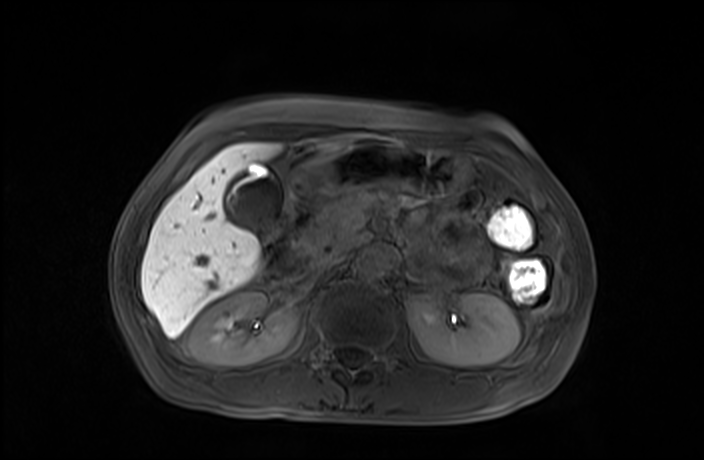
Gd-EOB-DTPA MRI, hepatobiliary phase, before liver resection, axial slice.
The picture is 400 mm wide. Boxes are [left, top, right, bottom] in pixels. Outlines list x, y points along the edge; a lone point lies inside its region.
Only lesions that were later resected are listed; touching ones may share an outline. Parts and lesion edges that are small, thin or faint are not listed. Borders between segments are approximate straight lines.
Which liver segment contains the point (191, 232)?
Couinaud segment V.
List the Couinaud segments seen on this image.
Couinaud segments IV, V and VI.
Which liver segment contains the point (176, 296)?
Couinaud segment VI.